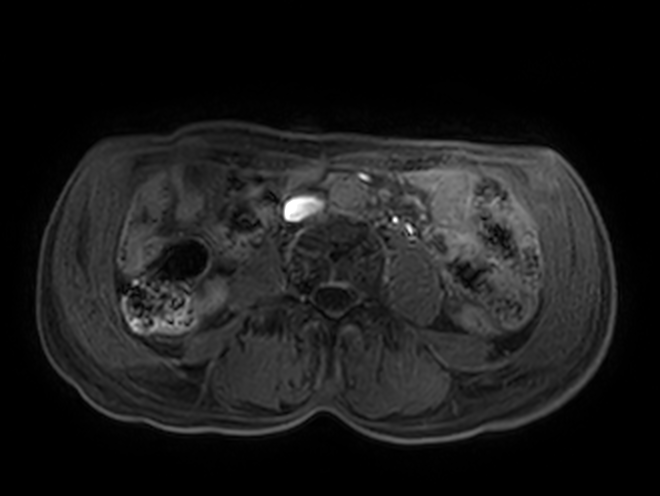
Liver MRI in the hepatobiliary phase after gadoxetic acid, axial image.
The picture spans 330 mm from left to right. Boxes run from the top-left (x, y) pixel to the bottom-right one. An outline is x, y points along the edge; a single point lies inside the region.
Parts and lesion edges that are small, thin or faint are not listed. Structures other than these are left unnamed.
{"right paraspinal muscle group": "outline 246,334 266,340 279,334 280,350 295,348 303,375 291,387 309,386 303,401 284,403 280,397 274,409 251,399 228,403 218,393 214,378 228,363 228,344 237,340 243,350", "left paraspinal muscle group": "outline 372,346 381,354 380,372 388,348 431,356 437,369 447,372 441,403 415,413 405,409 385,415 364,413 350,396 356,393 360,364"}